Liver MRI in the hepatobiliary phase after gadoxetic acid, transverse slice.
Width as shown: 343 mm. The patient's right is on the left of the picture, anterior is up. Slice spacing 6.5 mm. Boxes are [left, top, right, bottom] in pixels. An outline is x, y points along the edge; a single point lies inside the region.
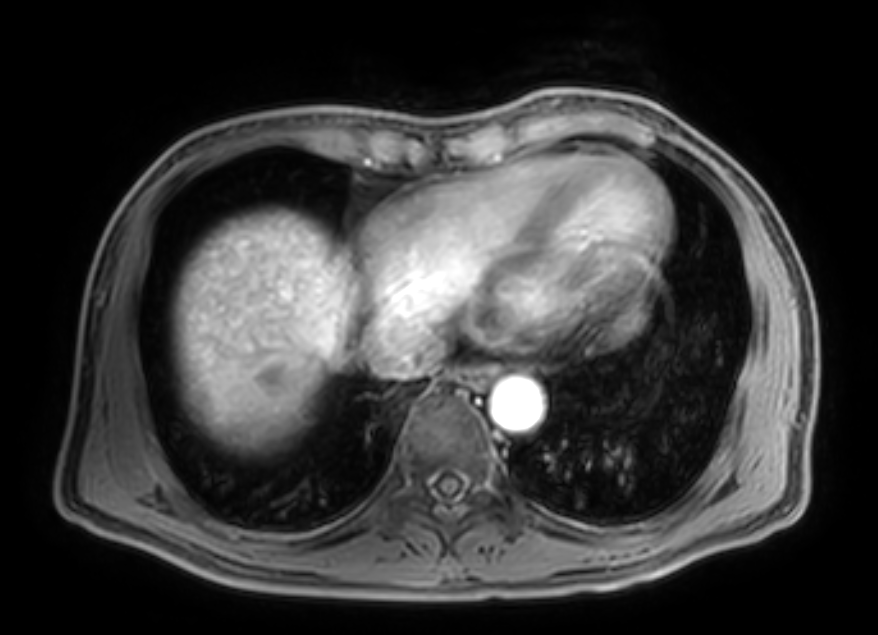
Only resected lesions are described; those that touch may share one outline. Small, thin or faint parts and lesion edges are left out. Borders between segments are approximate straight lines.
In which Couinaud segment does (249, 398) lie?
Segment VII.
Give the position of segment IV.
Outline 265,211 298,214 299,217 315,221 318,226 321,226 329,235 332,244 330,247 335,252 335,258 339,265 338,277 322,259 314,255 315,253 301,239 271,219.
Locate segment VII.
Outline 177,341 328,352 333,353 333,362 320,401 280,446 230,448 188,409 190,383.
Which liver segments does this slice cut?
Segments IV, VII and VIII.
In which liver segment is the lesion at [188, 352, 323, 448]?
Segment VII.
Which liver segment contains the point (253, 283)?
Segment VIII.